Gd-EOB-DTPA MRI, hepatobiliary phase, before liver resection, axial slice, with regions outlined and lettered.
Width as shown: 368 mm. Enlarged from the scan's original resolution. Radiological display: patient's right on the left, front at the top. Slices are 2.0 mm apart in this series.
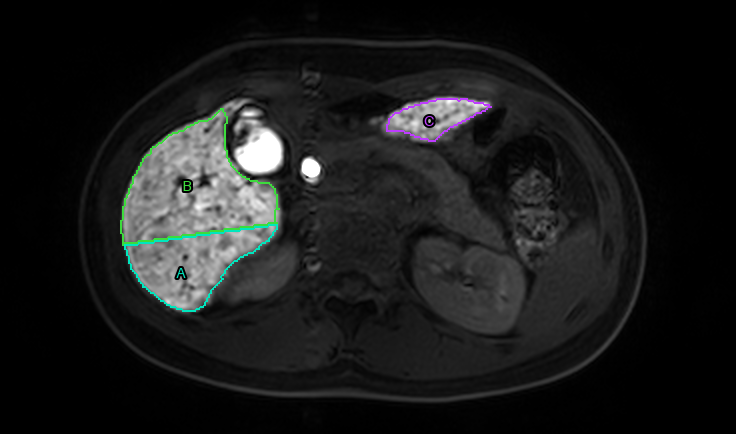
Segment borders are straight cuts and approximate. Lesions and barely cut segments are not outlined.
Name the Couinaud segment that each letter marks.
A: segment 6
B: segment 5
C: segment 3